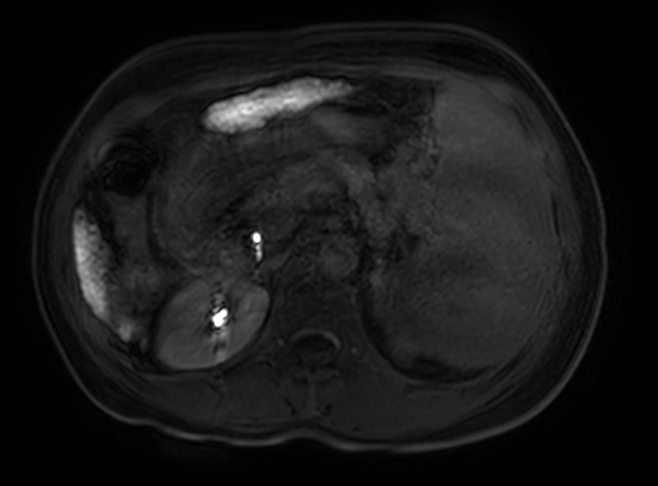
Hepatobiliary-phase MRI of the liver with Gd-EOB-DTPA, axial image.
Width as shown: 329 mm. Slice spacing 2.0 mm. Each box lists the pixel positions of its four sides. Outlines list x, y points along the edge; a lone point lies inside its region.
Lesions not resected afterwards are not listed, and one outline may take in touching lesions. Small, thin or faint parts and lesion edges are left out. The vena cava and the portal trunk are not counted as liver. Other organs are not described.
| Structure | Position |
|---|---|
| liver | outline (74, 214) (81, 214) (89, 218) (103, 236) (103, 243) (111, 258) (107, 274) (109, 313) (113, 321) (126, 334) (129, 334) (131, 339) (118, 337) (110, 324) (99, 313) (96, 313) (84, 295) (80, 264) (76, 255) (76, 242) (72, 233) and outline (288, 78) (341, 78) (357, 85) (348, 87) (345, 95) (329, 99) (322, 97) (304, 105) (299, 111) (288, 109) (276, 115) (265, 127) (242, 131) (237, 135) (212, 133) (200, 127) (198, 120) (210, 106) (234, 98) (245, 98) (266, 84) |
| spleen | outline (450, 78) (487, 92) (523, 126) (545, 166) (553, 214) (553, 259) (543, 301) (519, 341) (481, 365) (452, 365) (410, 345) (396, 325) (390, 299) (392, 270) (425, 250) (436, 233) (442, 152) (432, 112) (440, 84) |
This slice passes through no resected lesion.